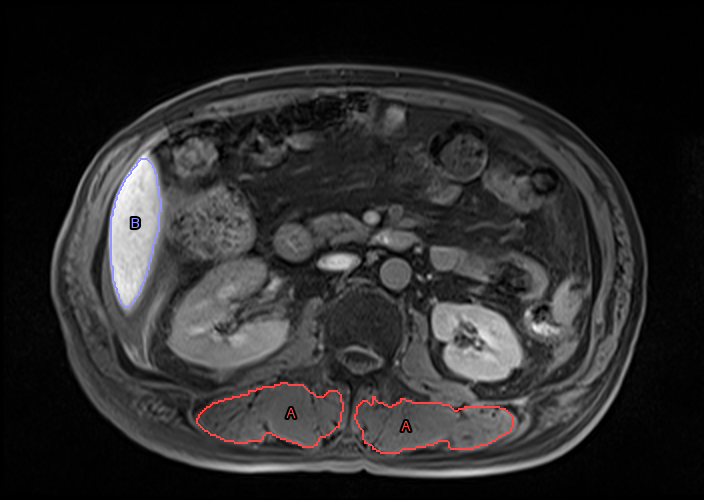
Hepatobiliary-phase MRI of the liver with Gd-EOB-DTPA, axial image, with lettered outlines.
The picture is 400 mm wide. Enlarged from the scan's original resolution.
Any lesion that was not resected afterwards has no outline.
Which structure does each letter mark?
A: back muscle group (paraspinal)
B: liver